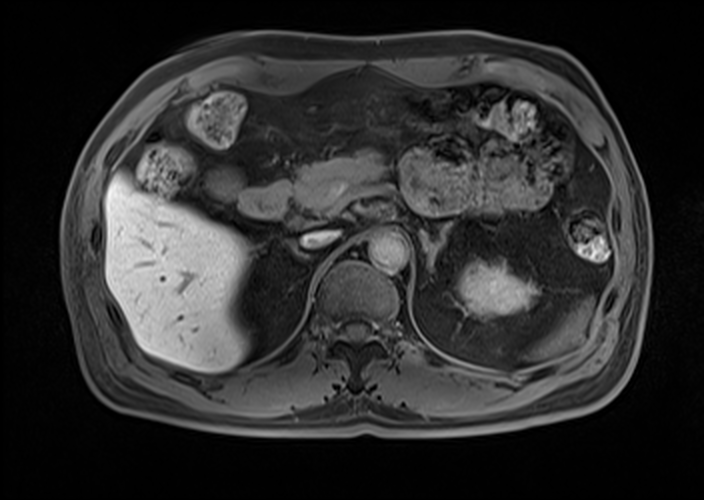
Gadoxetic acid (Gd-EOB-DTPA) enhanced liver MRI, hepatobiliary phase, transverse slice.
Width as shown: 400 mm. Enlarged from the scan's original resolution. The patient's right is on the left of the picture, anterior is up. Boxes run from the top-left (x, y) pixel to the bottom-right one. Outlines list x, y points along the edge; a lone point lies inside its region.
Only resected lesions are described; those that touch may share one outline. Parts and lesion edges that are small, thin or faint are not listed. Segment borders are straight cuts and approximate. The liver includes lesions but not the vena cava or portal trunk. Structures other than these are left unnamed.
Findings:
- Liver: (104, 172) to (247, 373)
- Spleen: outline 588,298 593,298 595,303 591,308 591,313 587,316 587,323 577,333 574,333 569,341 541,355 524,355 526,350 534,344 557,334 562,329 562,326 568,323 572,314 586,303
- Right paraspinal muscle group: (206, 356) to (349, 411)
- Left paraspinal muscle group: (360, 354) to (511, 411)
No resected lesion lies on this slice.